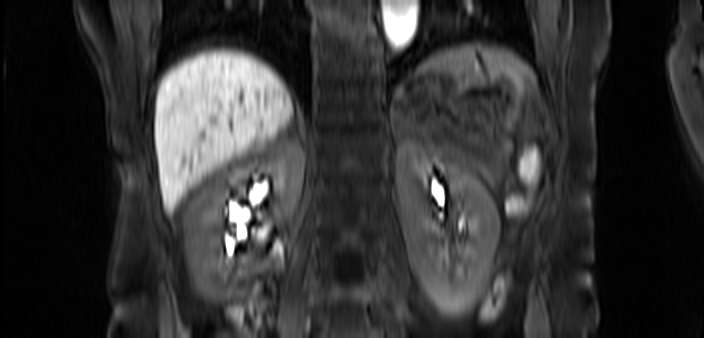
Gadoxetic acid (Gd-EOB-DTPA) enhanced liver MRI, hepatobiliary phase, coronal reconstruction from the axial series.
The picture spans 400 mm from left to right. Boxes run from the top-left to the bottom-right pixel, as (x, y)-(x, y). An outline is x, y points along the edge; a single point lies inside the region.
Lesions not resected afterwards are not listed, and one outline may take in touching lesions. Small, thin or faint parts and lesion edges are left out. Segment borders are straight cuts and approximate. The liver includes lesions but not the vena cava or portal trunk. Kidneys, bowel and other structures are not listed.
{"liver": "outline (197, 53) (248, 53) (251, 58) (264, 63) (287, 91) (291, 114) (268, 142) (247, 147) (237, 157) (229, 157) (226, 163) (205, 173) (198, 184) (183, 191) (172, 210) (167, 210) (160, 188) (154, 135) (156, 96) (164, 75) (177, 63) (194, 58)", "spleen": "outline (451, 137) (466, 137) (467, 141) (469, 143) (497, 143) (497, 146) (496, 147) (485, 147) (482, 152) (473, 152) (470, 147) (465, 147) (463, 142) (451, 142) (450, 141)"}
No resected lesion lies on this slice.